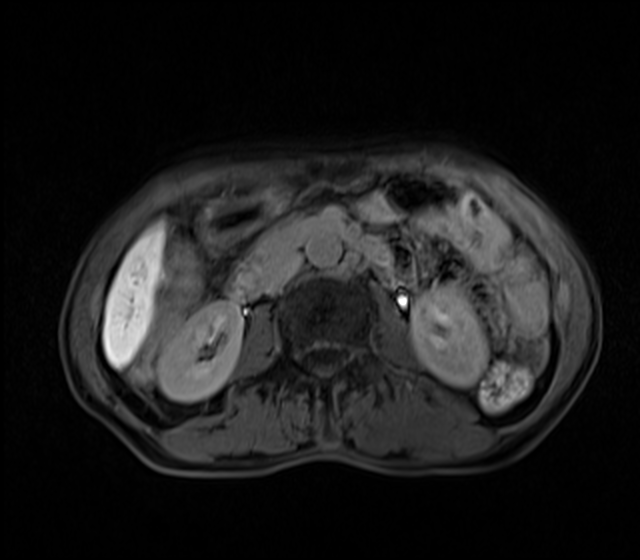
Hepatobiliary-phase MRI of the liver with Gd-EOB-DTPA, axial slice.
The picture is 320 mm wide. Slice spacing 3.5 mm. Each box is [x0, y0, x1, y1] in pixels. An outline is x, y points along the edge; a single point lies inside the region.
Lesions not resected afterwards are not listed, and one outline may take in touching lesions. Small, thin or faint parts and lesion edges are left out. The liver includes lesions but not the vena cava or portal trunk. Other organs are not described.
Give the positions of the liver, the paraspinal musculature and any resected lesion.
Liver: [104, 216, 165, 369]. The right paraspinal musculature lies at [168, 392, 309, 455]. The left paraspinal musculature occupies [340, 388, 489, 455].